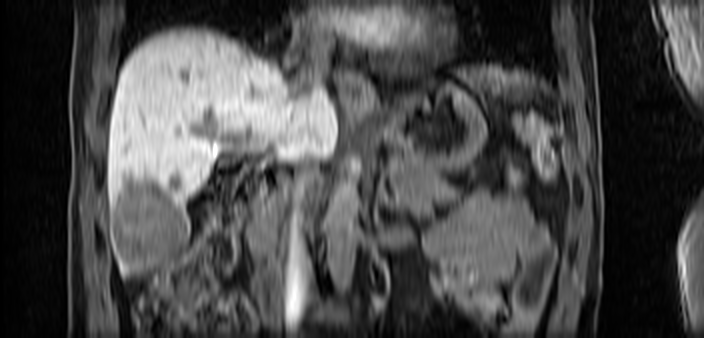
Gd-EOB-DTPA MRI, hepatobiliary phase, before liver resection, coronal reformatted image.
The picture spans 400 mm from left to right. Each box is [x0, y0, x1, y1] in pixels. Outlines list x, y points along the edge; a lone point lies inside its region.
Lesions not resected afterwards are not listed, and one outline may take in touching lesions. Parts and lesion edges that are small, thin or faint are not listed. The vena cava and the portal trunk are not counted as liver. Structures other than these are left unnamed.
The liver is seen at outline 163,26 214,26 255,58 282,69 295,95 320,79 335,107 337,141 331,157 278,157 272,147 217,152 207,183 185,207 187,246 171,252 170,263 135,268 123,279 106,194 110,112 124,59 137,42. The focal liver lesion lies at outline 128,180 159,180 181,215 187,217 187,246 181,247 179,252 167,252 156,268 127,268 116,252 112,217 118,196 126,194, longest diameter 53 mm here, hypointense to the surrounding liver.